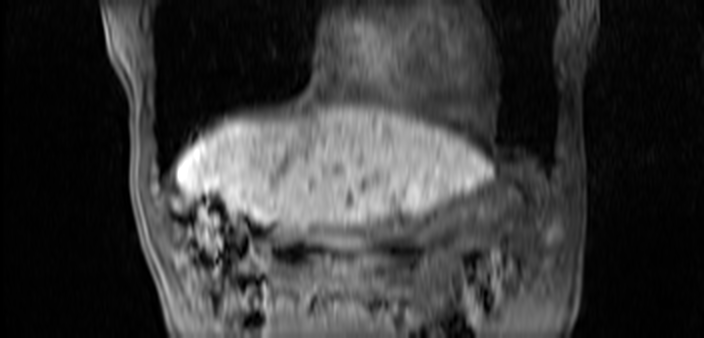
Hepatobiliary-phase MRI of the liver with Gd-EOB-DTPA, coronal reformat.
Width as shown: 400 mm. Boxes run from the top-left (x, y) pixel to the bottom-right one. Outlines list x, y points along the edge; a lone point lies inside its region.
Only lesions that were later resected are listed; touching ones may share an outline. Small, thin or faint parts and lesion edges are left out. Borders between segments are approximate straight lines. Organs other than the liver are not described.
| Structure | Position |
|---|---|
| segment II | (310, 106) to (481, 152) |
| segment III | (220, 153) to (495, 231) |
| segment IV | outline 263,111 318,111 319,125 309,128 311,152 283,157 269,165 268,173 235,173 219,194 182,194 174,180 182,149 192,138 202,137 202,128 217,121 |
This slice passes through no resected lesion.